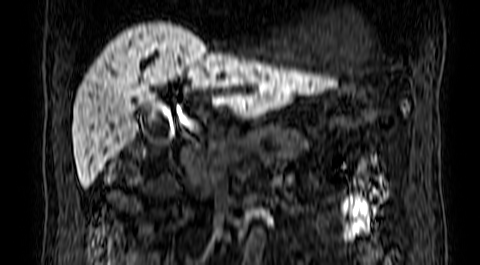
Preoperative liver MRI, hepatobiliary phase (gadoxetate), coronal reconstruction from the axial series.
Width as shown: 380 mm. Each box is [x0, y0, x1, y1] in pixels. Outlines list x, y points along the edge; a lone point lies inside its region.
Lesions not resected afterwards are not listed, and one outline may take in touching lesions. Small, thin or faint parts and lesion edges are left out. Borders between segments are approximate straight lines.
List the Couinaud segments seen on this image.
Segments 2, 3, 4, 5 and 8.
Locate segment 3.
Outline 217,91 320,92 309,92 308,95 294,95 285,105 281,105 280,108 266,110 265,113 260,115 239,115 227,108 226,105 217,105 216,102 213,102.
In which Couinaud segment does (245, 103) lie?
Segment 3.